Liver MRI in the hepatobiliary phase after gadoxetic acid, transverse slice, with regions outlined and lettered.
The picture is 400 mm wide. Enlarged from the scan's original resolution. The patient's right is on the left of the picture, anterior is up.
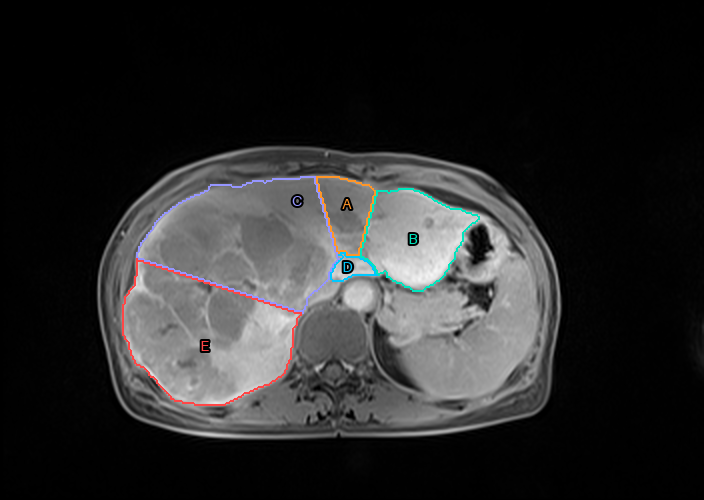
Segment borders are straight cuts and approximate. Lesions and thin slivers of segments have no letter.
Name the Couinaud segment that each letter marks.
A: Couinaud segment IV
B: Couinaud segment II
C: Couinaud segment VIII
D: Couinaud segment I
E: Couinaud segment VII